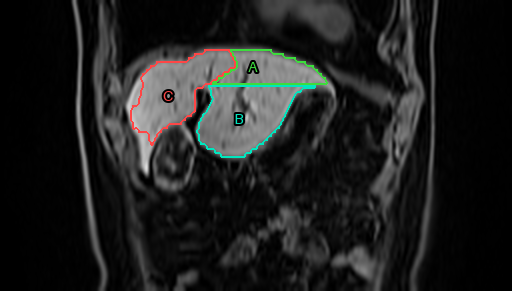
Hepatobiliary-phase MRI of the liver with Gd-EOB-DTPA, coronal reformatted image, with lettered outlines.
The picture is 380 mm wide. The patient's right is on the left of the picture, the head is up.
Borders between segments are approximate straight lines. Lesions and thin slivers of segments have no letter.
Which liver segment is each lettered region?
A: segment II (left lateral section, superior)
B: segment III (left lateral section, inferior)
C: segment IV (left medial section)